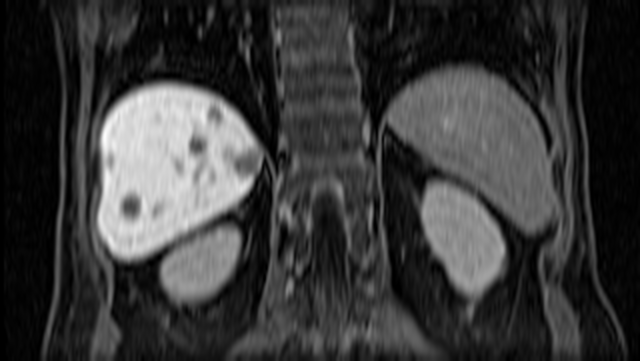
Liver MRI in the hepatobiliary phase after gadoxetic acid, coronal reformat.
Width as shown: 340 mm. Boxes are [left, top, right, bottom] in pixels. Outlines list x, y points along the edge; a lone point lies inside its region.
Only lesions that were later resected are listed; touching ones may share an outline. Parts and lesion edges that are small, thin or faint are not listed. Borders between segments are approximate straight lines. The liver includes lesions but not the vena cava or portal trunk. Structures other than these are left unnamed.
{"liver": "[98, 85, 263, 258]", "spleen": "[388, 62, 551, 230]", "focal liver lesion 1": "[106, 152, 115, 168]; located in segment 6 with extension into segment 7; measuring 9 mm on this slice", "focal liver lesion 2": "[120, 192, 141, 225]; in segment 6; measuring 18 mm on this slice; darker than the surrounding parenchyma", "focal liver lesion 3": "[188, 130, 209, 157] and [206, 102, 229, 129]; located in segment 7; measuring 16 mm on this slice (largest piece); hypointense to the surrounding liver", "focal liver lesion 4": "[232, 147, 261, 179]; lying in segment 6, partly also segment 7; 21 mm across on this slice; hypointense to the surrounding liver"}